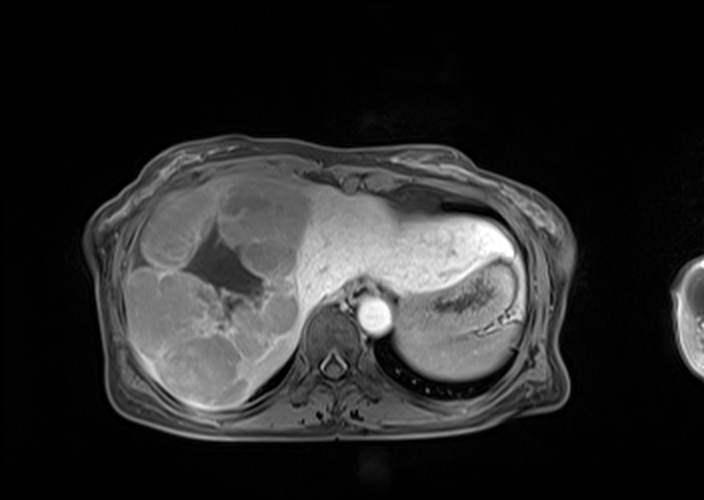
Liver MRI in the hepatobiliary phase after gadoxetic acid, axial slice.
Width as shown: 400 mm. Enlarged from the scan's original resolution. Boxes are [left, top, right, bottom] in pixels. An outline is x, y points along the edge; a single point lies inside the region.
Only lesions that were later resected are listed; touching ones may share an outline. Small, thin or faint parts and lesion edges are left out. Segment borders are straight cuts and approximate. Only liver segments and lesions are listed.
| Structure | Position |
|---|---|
| segment II (left lateral section, superior) | outline 390,212 396,218 412,220 437,220 448,216 481,218 505,234 513,246 513,257 511,261 501,257 492,259 451,287 431,293 408,291 407,297 396,295 367,273 346,279 |
| segment IV (left medial section) | outline 318,186 331,188 344,196 367,194 381,198 393,208 347,277 342,271 |
| segment VII (right posterior section, superior) | outline 132,258 307,314 291,357 260,383 239,407 190,409 182,405 144,371 136,355 126,313 126,288 |
| segment VIII (right anterior section, superior) | outline 234,172 273,174 317,186 345,281 333,293 326,293 309,313 294,311 143,259 134,259 142,230 168,192 186,186 203,186 216,176 |
| liver lesion | outline 252,176 299,180 317,202 315,223 297,272 303,286 297,341 291,357 239,403 200,403 174,391 144,363 126,313 128,270 142,230 168,198 224,178; in segments VII and VIII; measuring 140 mm on this slice |